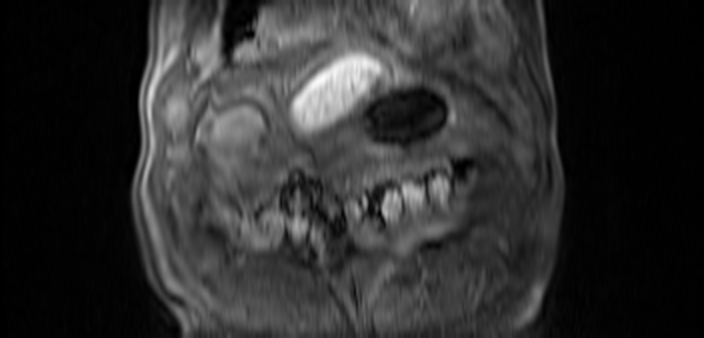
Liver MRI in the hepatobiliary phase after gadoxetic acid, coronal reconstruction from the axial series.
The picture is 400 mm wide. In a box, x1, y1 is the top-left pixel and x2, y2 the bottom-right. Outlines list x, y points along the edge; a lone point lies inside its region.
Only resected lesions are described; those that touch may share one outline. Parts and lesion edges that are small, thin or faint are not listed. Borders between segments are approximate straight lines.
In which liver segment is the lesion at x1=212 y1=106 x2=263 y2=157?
Couinaud segment IV.
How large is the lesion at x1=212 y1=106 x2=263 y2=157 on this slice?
About 35 mm.
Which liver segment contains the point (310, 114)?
Couinaud segment III.
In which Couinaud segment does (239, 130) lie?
Couinaud segment IV.
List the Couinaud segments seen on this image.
Couinaud segments II, III and IV.
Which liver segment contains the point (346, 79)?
Couinaud segment II.